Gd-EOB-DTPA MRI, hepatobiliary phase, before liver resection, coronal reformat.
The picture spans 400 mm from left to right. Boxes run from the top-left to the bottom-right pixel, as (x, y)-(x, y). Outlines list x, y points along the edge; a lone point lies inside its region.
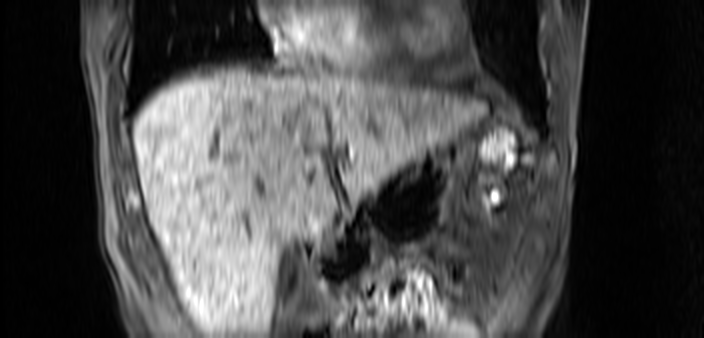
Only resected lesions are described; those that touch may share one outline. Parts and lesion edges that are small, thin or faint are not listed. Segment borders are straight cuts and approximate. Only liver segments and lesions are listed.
Segment 2 is seen at outline (291, 79) (431, 85) (449, 100) (482, 100) (487, 120) (479, 120) (470, 131) (461, 131) (443, 147) (328, 147) (332, 141) (328, 133) (340, 125) (332, 112) (342, 107) (331, 105) (332, 96) (324, 89) (291, 89). Segment 3 is seen at outline (328, 148) (443, 148) (443, 151) (419, 157) (416, 163) (403, 163) (404, 173) (391, 173) (375, 194) (367, 194) (364, 200) (345, 200) (340, 194) (338, 165) (334, 162) (338, 154) (328, 152). Segment 4 occupies outline (243, 79) (288, 79) (291, 90) (324, 90) (329, 104) (341, 107) (331, 112) (339, 125) (327, 133) (323, 165) (337, 207) (326, 231) (273, 237) (256, 225) (270, 207) (256, 204) (238, 157) (244, 107) (236, 85). Segment 5 lies at (146, 200)-(283, 337). Segment 7 occupies outline (175, 84) (178, 89) (165, 93) (196, 100) (183, 114) (197, 120) (179, 120) (169, 128) (181, 143) (173, 151) (185, 157) (167, 159) (171, 172) (147, 186) (155, 194) (146, 200) (132, 128) (146, 101) (154, 100) (164, 85). Segment 8 occupies outline (193, 69) (243, 70) (235, 141) (256, 200) (148, 199) (156, 194) (148, 186) (172, 172) (168, 159) (186, 157) (170, 132) (198, 120) (184, 114) (198, 101) (166, 91).
This slice passes through no resected lesion.